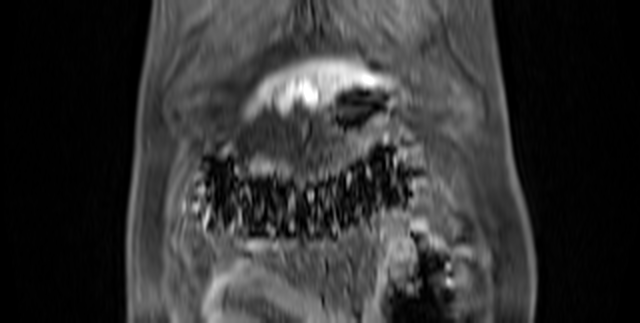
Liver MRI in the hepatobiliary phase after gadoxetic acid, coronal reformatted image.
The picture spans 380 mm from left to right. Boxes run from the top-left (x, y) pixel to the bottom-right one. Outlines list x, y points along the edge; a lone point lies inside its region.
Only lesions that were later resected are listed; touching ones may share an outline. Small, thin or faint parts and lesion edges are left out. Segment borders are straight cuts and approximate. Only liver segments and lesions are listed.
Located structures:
- Couinaud segment II: outline 302,61 361,61 365,71 375,71 377,76 390,76 391,79 268,79 268,76 276,76 278,71 286,71 288,66 300,66
- Couinaud segment III: outline 274,81 383,81 383,84 371,85 368,90 339,90 326,110 291,110 288,115 279,115 278,107 270,100
- Couinaud segment IV: outline 267,76 269,81 273,81 269,92 269,100 265,100 262,105 259,105 257,109 253,110 249,115 246,109 248,102 254,99 258,87 262,84
- Focal liver lesion: outline 295,76 301,81 310,81 313,86 319,87 322,110 291,110 288,115 278,114 274,92 284,91 286,82 292,81; lying in Couinaud segment III; longest diameter 31 mm here